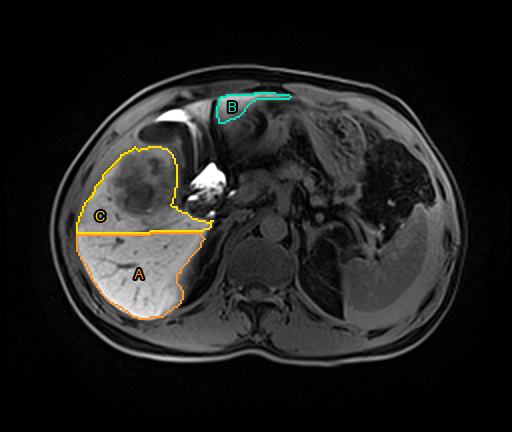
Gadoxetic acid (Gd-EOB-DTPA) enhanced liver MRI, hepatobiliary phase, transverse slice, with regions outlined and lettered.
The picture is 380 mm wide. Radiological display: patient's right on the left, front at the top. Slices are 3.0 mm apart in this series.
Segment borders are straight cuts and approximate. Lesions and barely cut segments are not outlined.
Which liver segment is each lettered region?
A: segment VI
B: segment III
C: segment V